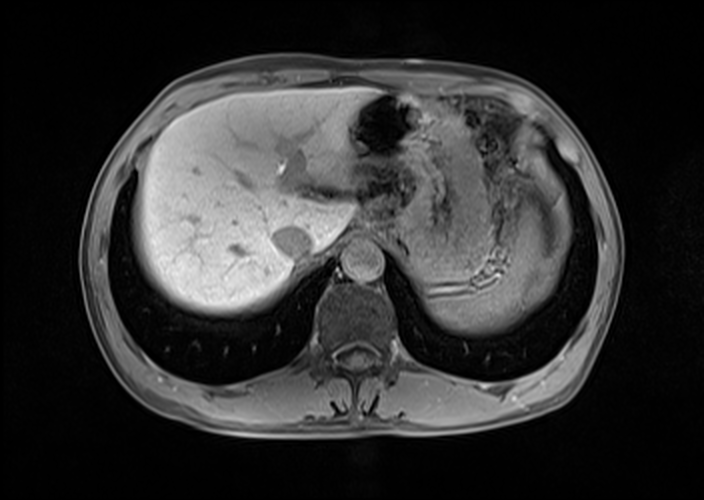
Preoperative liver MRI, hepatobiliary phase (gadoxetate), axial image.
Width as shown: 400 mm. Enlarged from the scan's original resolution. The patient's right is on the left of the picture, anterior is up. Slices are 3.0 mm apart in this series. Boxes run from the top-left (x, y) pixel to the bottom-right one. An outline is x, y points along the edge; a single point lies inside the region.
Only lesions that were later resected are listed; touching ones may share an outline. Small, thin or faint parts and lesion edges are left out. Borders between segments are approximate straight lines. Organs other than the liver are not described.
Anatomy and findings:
- S1: outline 304,200 355,200 359,211 325,249 312,253 308,234 298,229
- S2: outline 344,86 371,88 375,93 357,106 347,124 347,161 341,177 337,181 326,181 323,175 316,173 312,181 290,88
- S4: outline 278,90 291,92 311,176 301,194 303,201 297,225 184,117 192,108 220,96
- S7: outline 266,242 281,248 293,265 271,293 241,309 202,309 170,293 154,271 160,266
- S8: outline 180,116 297,227 274,231 271,234 273,241 154,269 146,261 138,237 140,188 150,146
This slice passes through no resected lesion.